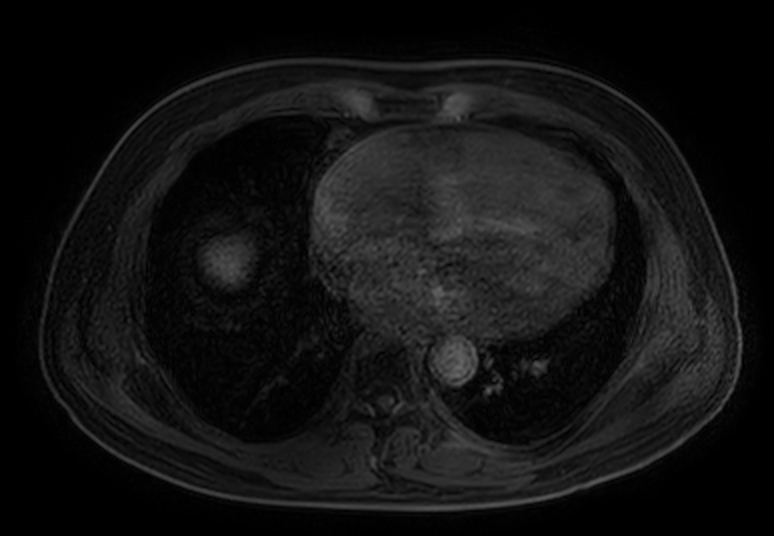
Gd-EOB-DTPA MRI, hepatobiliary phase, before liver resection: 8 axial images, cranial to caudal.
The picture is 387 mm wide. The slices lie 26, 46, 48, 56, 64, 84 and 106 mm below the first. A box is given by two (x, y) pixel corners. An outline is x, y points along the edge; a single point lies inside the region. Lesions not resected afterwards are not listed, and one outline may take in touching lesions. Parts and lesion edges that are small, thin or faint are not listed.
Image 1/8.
Cuts the liver.
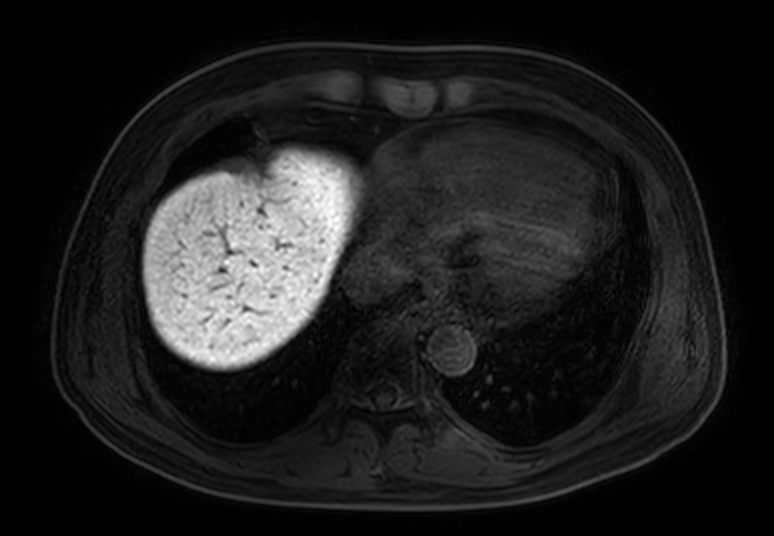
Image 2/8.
Cuts the liver.
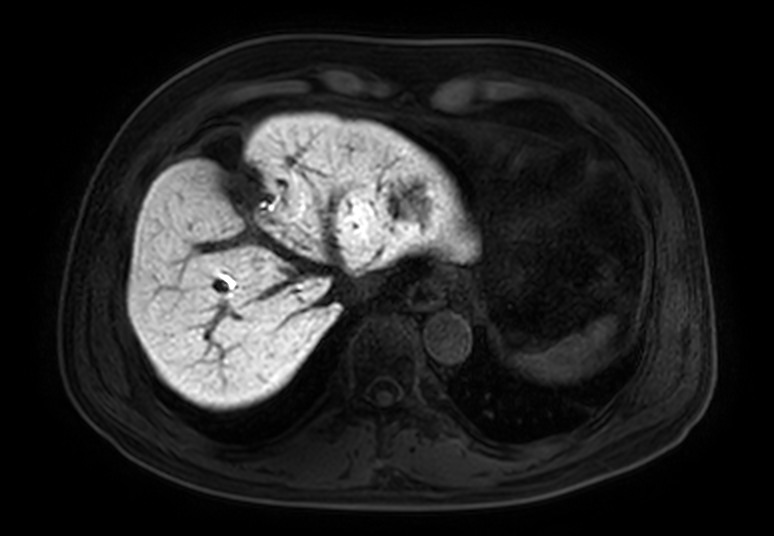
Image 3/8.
Cuts the liver. Focal liver lesion at (386, 174)-(435, 235), 31 mm across on this slice, hypointense relative to the liver.
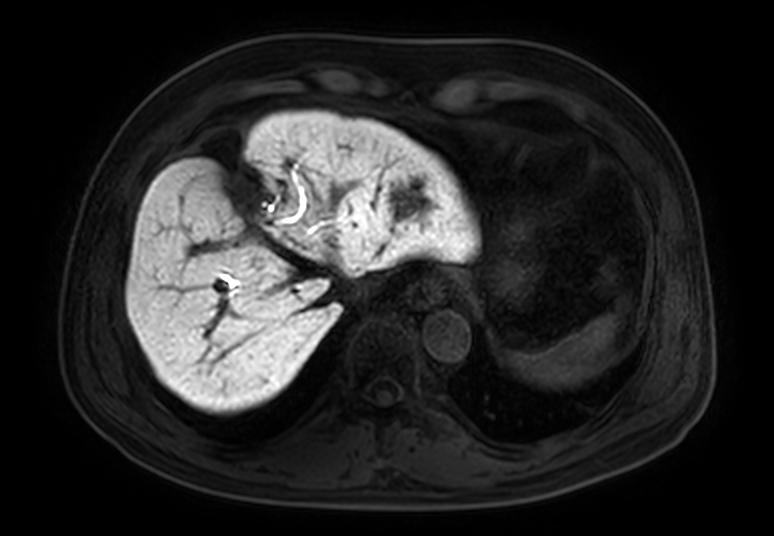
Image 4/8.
Cuts the liver. Focal liver lesion at (382, 172)-(441, 237), 37 mm across on this slice.
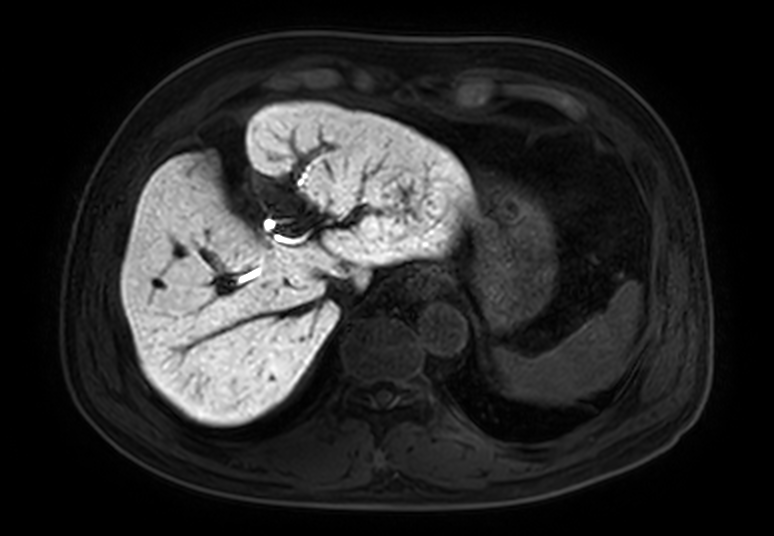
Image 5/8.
Cuts the liver. Focal liver lesion at (376, 170)-(447, 239), longest diameter 39 mm here.
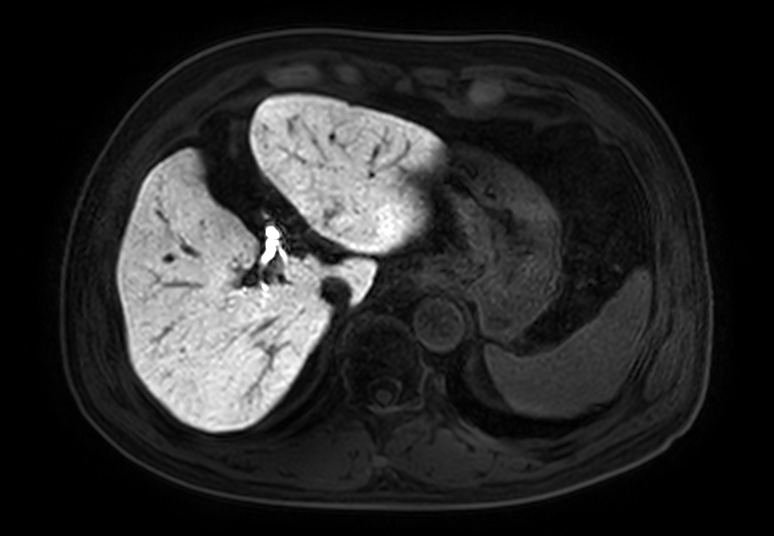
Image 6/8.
Cuts the liver.
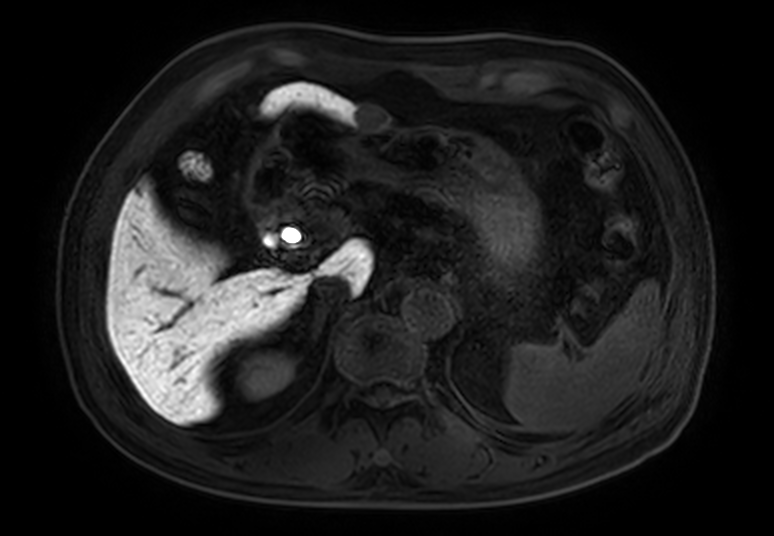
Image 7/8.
Cuts the liver.
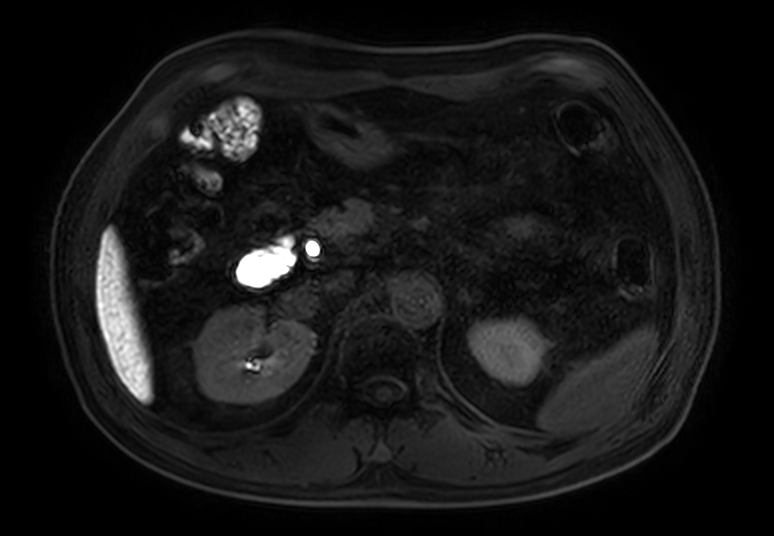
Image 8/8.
Cuts the liver.
Impression: focal liver lesion, up to 40 mm across; later resected. Pathology result on record: hepatocellular carcinoma with intrahepatic cholangiocarcinoma. Non-tumoral liver on pathology: hepatitis.